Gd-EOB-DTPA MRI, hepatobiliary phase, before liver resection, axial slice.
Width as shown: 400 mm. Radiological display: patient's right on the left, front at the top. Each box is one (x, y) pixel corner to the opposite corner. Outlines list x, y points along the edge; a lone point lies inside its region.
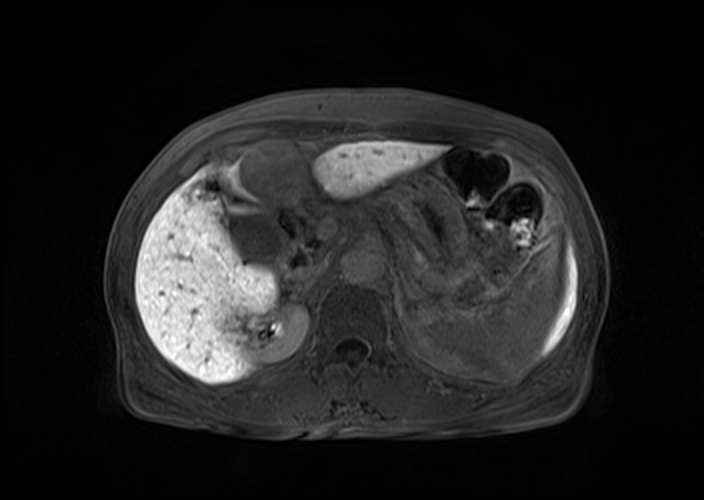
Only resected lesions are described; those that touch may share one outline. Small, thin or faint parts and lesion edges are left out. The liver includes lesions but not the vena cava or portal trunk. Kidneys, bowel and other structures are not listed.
The liver occupies outline 178,190 188,206 203,210 211,218 244,266 265,270 275,286 273,301 265,309 248,311 235,318 231,331 245,362 245,371 217,383 206,383 178,369 162,355 146,331 136,301 136,266 142,240 158,210 and point (274, 173) and outline 386,140 449,147 445,153 398,171 357,193 338,195 324,187 316,171 318,156 340,144 and outline 568,244 571,244 575,256 575,271 577,272 575,309 563,335 557,340 551,351 542,357 544,342 550,335 566,299 566,290 568,289. The spleen is seen at outline 550,248 557,250 561,260 557,264 561,273 557,274 555,321 547,339 523,367 490,371 434,339 432,332 438,322 465,316 476,324 489,324 492,318 505,314 528,283 542,252. The right paraspinal muscle group lies at (302, 397). The left paraspinal muscle group lies at (406, 394). Focal liver lesion: outline 268,140 293,146 303,156 309,170 309,195 295,211 264,207 246,195 230,177 230,168 244,148, longest diameter 48 mm here, darker than the surrounding parenchyma.